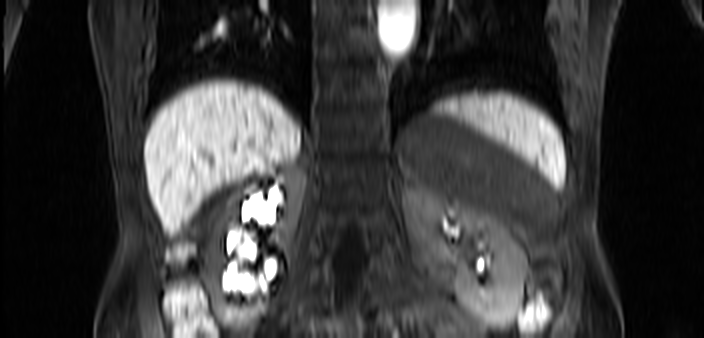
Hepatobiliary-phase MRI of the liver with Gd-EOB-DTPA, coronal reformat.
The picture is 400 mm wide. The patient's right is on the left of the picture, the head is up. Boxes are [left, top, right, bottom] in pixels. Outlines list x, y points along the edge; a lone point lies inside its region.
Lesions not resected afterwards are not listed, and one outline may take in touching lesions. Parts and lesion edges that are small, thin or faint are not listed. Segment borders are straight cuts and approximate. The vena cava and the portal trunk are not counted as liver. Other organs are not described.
The liver is seen at box [144, 79, 299, 237] and outline 475,90 508,90 511,95 518,95 545,112 547,120 559,128 563,143 567,172 562,189 555,189 546,175 538,172 536,163 527,163 518,152 511,152 505,142 491,142 488,136 479,136 470,130 466,120 434,114 441,100 448,100 451,95 472,95. The spleen lies at outline 411,121 458,121 499,143 517,164 528,164 549,180 553,220 533,221 526,210 496,194 446,194 431,179 421,179 422,170 410,162 404,141.